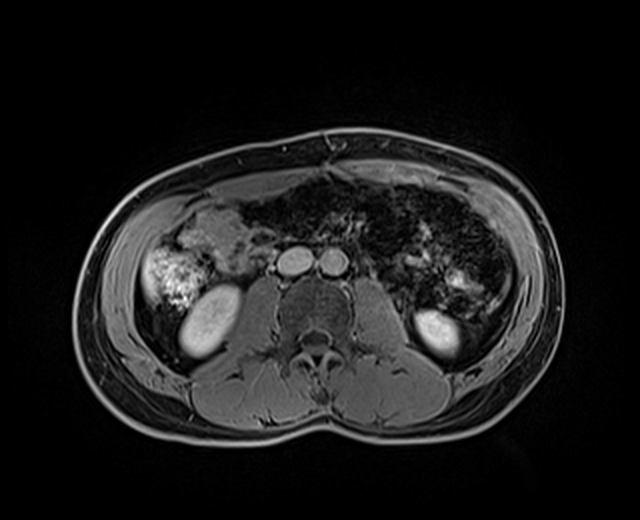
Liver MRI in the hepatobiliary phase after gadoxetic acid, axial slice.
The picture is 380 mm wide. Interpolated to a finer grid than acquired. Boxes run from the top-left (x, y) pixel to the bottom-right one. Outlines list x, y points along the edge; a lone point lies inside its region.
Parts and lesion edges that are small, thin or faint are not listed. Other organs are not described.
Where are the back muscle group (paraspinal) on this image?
The right back muscle group (paraspinal) occupies (196, 362) to (313, 425). The left back muscle group (paraspinal) is seen at (330, 362) to (449, 421).